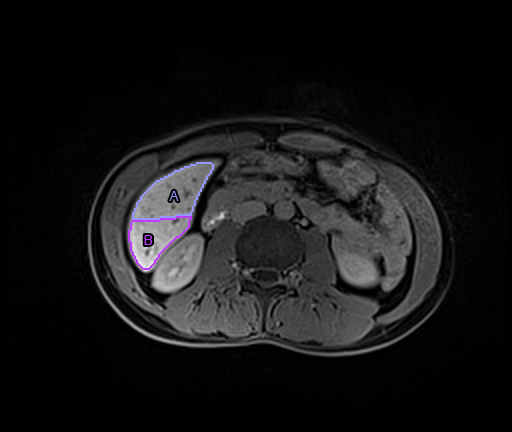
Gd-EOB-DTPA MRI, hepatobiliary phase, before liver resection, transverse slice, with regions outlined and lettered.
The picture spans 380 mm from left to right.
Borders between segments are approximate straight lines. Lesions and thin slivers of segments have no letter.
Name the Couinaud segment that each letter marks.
A: segment 5
B: segment 6